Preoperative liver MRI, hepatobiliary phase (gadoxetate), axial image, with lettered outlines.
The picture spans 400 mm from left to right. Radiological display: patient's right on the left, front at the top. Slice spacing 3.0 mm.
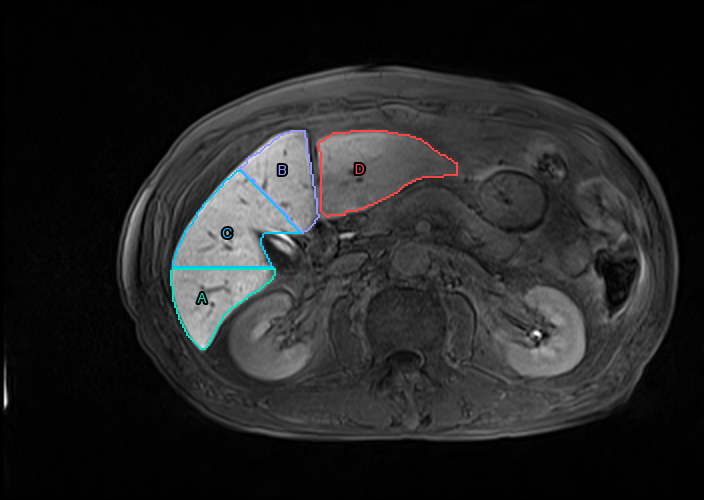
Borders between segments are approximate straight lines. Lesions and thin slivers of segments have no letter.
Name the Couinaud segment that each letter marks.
A: S6
B: S4
C: S5
D: S3